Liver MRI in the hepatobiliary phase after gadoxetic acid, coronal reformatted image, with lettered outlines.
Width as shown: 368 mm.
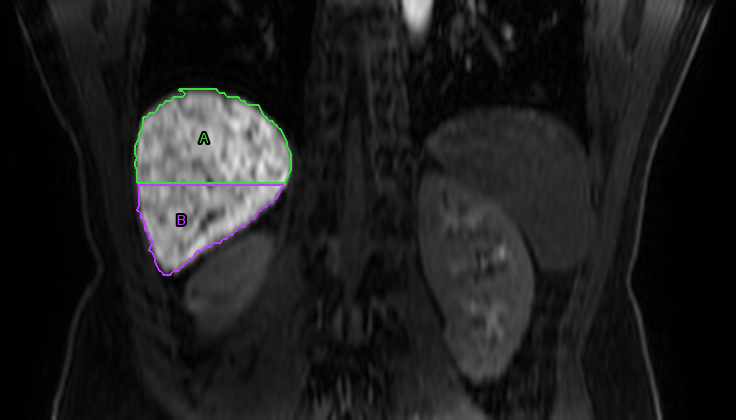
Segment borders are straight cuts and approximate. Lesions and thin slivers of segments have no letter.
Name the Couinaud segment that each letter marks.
A: S7
B: S6